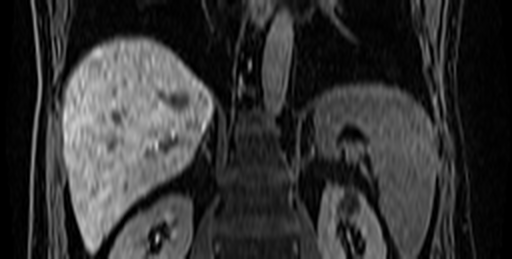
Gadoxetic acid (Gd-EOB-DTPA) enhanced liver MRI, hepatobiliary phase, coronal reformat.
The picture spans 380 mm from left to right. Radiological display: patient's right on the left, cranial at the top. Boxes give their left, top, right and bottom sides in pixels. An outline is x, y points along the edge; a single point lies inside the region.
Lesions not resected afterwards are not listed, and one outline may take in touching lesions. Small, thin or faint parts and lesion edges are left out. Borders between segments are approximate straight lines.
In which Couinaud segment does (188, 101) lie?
S7.
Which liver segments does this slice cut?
S5, S6, S7 and S8.
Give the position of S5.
Outline (64, 121) (167, 122) (167, 132) (155, 156) (147, 163) (141, 175) (137, 191) (139, 197) (119, 215) (111, 229) (103, 235) (96, 250) (88, 249) (72, 205) (70, 175) (64, 156).